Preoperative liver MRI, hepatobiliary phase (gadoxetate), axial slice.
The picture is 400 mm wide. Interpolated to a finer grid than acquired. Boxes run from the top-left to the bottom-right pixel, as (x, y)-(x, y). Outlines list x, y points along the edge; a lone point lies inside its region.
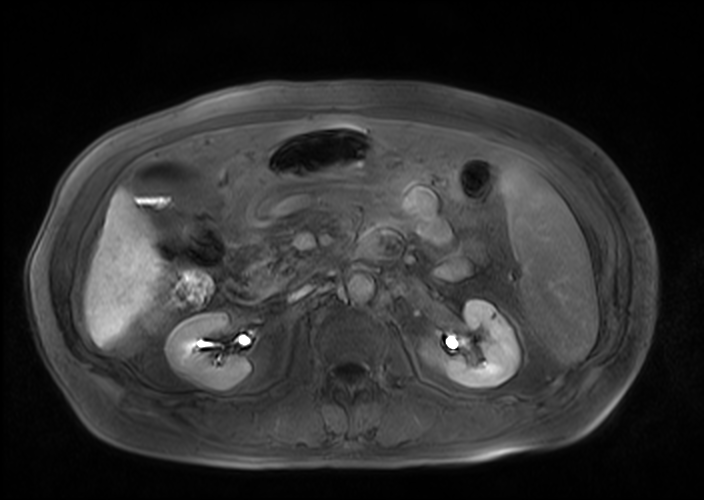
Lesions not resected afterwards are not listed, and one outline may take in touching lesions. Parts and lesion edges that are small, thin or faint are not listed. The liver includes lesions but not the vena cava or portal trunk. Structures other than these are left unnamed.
Liver: outline (118, 188) (129, 200) (161, 260) (161, 275) (151, 286) (153, 293) (141, 313) (105, 347) (98, 347) (82, 315) (82, 298) (106, 229) (110, 198). The spleen lies at outline (518, 176) (545, 178) (547, 187) (565, 200) (575, 229) (587, 246) (595, 298) (595, 337) (587, 353) (579, 359) (562, 359) (546, 345) (532, 312) (522, 301) (524, 264) (514, 249) (508, 215) (508, 188). The right back muscle group (paraspinal) is seen at (295, 418). Left back muscle group (paraspinal): (399, 417).